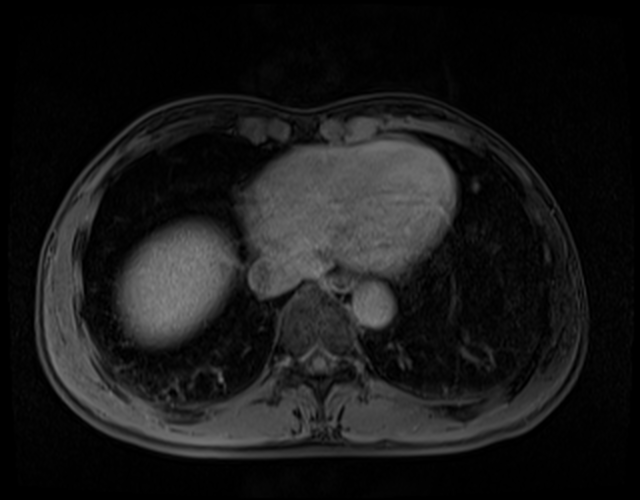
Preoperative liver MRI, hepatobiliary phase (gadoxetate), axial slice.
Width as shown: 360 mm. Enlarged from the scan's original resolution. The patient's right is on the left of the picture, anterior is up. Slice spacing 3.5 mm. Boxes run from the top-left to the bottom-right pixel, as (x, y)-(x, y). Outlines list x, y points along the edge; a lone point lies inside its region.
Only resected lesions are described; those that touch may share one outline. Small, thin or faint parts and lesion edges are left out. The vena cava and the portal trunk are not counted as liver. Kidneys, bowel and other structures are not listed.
{"liver": "outline (192, 224) (199, 224) (211, 232) (227, 260) (223, 287) (215, 301) (183, 331) (167, 337) (144, 333) (130, 323) (122, 307) (126, 276) (150, 240)"}
No lesion that was later resected is cut by this slice.